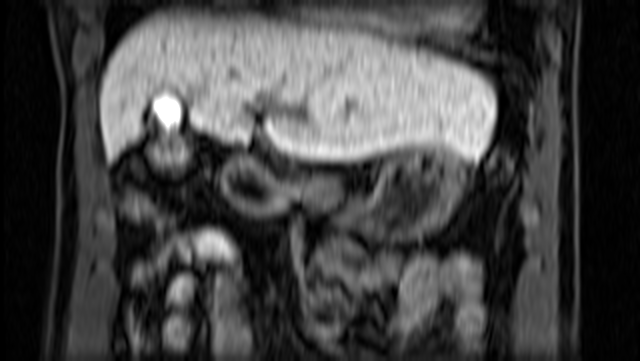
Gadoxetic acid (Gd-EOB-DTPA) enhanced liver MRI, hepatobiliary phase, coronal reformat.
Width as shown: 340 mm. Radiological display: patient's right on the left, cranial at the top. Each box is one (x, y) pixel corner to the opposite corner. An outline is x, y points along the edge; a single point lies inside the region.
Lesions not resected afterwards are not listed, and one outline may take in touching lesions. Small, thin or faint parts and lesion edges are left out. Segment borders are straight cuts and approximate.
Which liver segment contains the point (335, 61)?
Segment II.
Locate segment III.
Outline 491,95 495,117 478,157 463,157 438,140 369,151 366,157 295,157 292,151 275,146 266,128 266,119 284,105 282,96.
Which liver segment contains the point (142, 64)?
Segment VIII.
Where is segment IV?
Outline 171,11 264,17 267,23 294,23 301,29 301,54 281,95 257,95 247,108 253,114 253,128 246,146 207,134 190,122 188,97 172,89.
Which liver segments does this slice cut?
Segments II, III, IV, V and VIII.